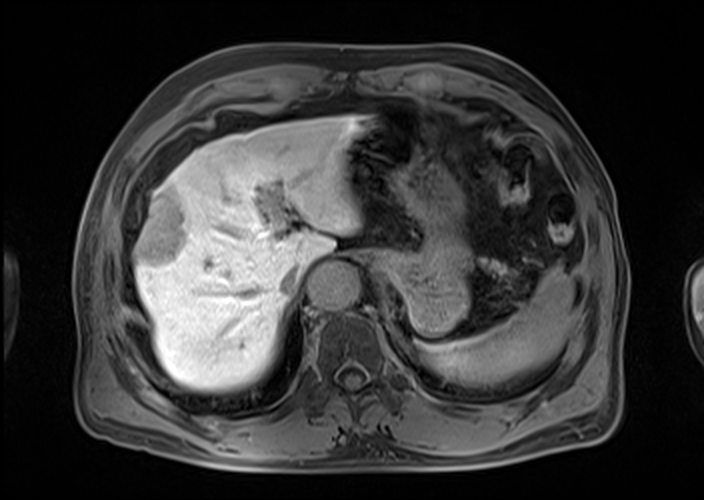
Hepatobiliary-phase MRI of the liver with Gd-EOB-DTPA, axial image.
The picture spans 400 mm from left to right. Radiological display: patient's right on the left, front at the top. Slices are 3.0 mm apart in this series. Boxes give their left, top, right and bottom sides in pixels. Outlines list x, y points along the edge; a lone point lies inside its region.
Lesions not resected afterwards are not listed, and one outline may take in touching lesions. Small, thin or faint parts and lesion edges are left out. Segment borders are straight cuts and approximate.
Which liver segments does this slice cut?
Couinaud segments I, III, IV, VII and VIII.
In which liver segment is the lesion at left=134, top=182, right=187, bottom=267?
Couinaud segment VIII, partly also Couinaud segment IV.
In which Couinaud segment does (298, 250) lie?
Couinaud segment I.
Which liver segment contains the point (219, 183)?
Couinaud segment IV.
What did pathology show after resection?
Hepatocellular carcinoma.